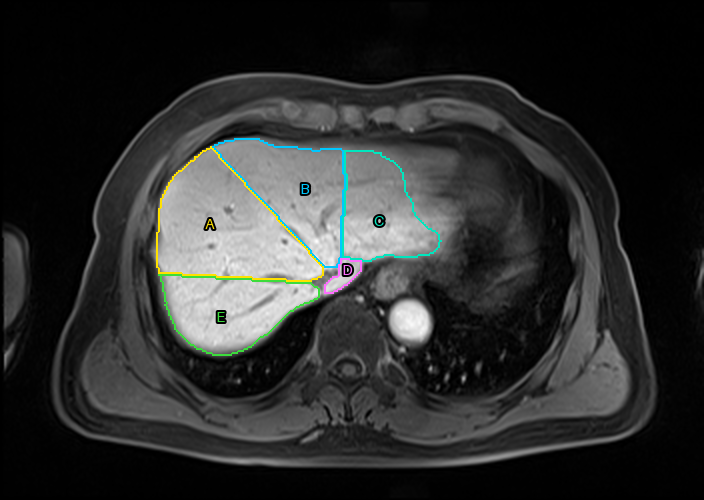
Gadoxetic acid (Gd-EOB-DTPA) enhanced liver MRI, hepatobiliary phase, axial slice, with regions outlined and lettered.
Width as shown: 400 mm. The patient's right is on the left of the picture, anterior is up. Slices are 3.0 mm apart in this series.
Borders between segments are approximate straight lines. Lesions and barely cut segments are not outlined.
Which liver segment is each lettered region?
A: segment VIII (right anterior section, superior)
B: segment IV (left medial section)
C: segment II (left lateral section, superior)
D: segment I (caudate lobe)
E: segment VII (right posterior section, superior)